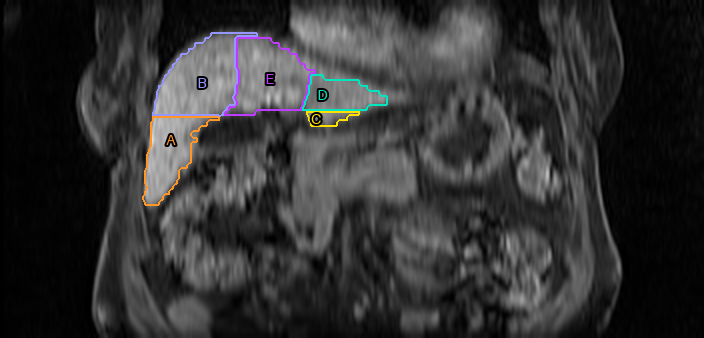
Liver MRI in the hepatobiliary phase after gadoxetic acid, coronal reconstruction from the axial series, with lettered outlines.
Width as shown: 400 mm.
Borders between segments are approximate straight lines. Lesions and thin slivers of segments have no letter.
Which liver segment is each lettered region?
A: S5
B: S8
C: S3
D: S2
E: S4